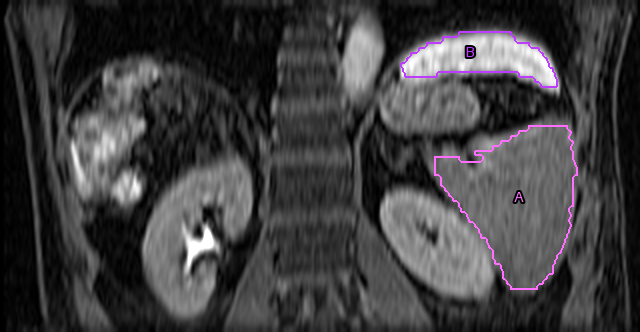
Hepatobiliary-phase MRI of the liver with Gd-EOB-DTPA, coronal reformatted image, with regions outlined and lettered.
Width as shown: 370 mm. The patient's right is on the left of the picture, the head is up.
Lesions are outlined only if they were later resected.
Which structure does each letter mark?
A: spleen
B: liver